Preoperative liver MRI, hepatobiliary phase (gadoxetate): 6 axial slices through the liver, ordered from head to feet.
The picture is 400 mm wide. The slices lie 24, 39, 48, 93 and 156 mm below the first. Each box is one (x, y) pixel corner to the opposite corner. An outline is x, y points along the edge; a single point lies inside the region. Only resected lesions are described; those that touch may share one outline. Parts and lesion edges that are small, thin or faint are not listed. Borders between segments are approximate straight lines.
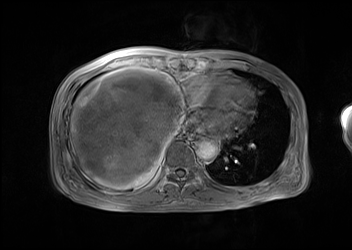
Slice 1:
Shows segments IV, VII and VIII. Lesion at (75, 68) to (180, 183), lying in segment VIII, partly also segments VII and IV, measuring 139 mm on this slice, darker than the surrounding parenchyma.
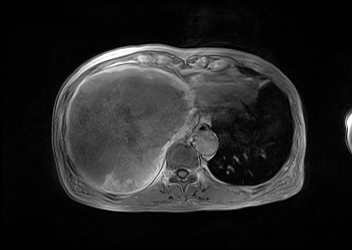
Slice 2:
Shows segments IV, VII and VIII. Lesion at (67, 68) to (189, 191), located in segment VIII with extension into segments VII and IV, measuring 153 mm on this slice, darker than the surrounding parenchyma.
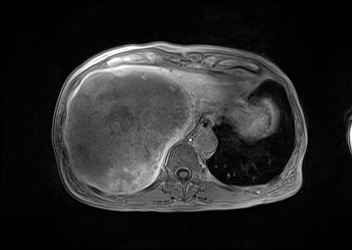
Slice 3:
Shows segments II, IV, VII and VIII. Lesion at (68, 68) to (192, 188), in segments IV, VII and VIII, 152 mm across on this slice, hypointense relative to the liver.
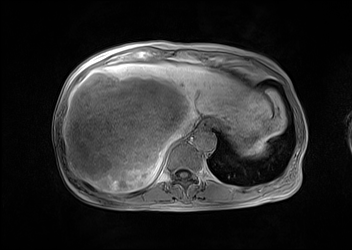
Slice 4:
Shows segments II, IV, VII and VIII. Lesion at (67, 71) to (188, 189), lying in segments IV, VII and VIII, measuring 150 mm on this slice, darker than the surrounding parenchyma.
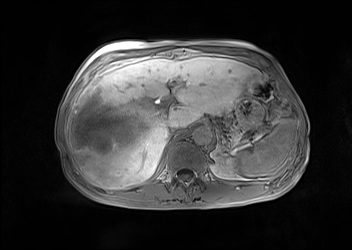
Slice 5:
Shows segments I, III, IV, VII and VIII. Lesion at (68, 85) to (143, 179), in segment VIII with extension into segment VII, 108 mm across on this slice, darker than the surrounding parenchyma.
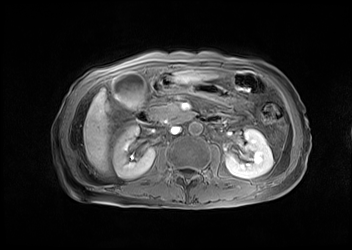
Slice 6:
Shows segments III, V and VI.
Impression: lesion in segment VIII, partly also segment VII, up to 154 mm across; later resected.